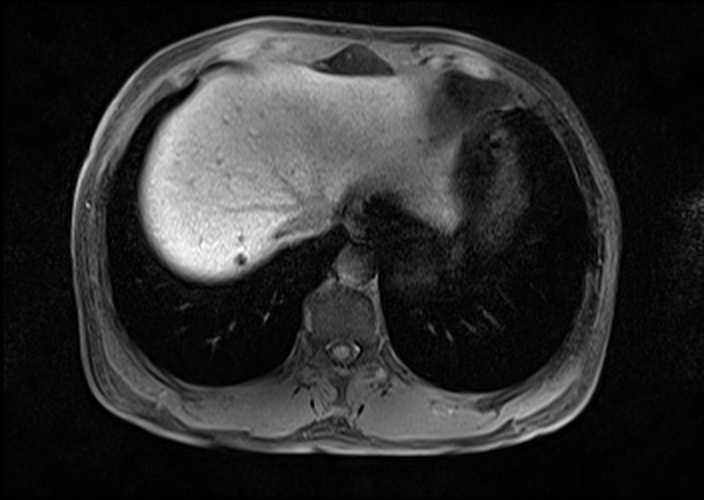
Preoperative liver MRI, hepatobiliary phase (gadoxetate), transverse slice.
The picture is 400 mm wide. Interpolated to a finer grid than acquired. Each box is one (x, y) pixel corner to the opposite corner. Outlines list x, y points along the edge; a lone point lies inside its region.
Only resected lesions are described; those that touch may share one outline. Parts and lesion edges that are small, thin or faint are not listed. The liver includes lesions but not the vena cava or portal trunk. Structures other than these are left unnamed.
The liver occupies (142, 64) to (455, 277).
This slice passes through no resected lesion.